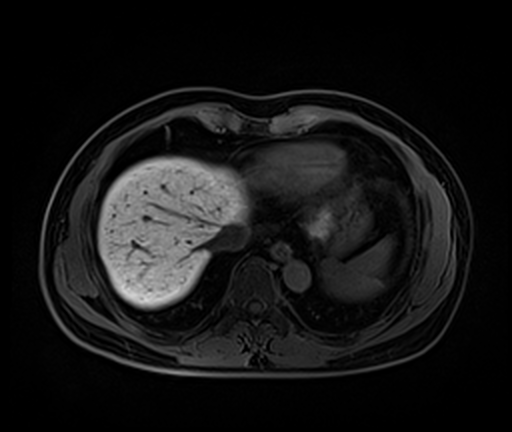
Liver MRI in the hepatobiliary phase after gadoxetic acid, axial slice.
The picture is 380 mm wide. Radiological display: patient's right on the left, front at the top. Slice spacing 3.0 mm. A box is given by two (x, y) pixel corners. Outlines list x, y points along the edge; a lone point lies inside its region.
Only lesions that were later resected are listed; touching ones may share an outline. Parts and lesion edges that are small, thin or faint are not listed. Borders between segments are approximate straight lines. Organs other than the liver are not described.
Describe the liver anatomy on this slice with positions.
S2 is seen at outline (186, 158) (210, 168) (227, 170) (241, 180) (247, 202) (247, 211) (243, 219) (223, 225) (218, 223) and box (308, 212)-(329, 235). S4: outline (152, 158) (185, 158) (217, 223) (221, 226) (219, 229) (192, 219) (177, 209) (116, 181) (130, 168). S7 is seen at outline (196, 250) (205, 250) (207, 261) (189, 289) (183, 295) (153, 307) (136, 305) (122, 297) (116, 291) (106, 267). S8 occupies outline (114, 182) (145, 194) (217, 231) (201, 249) (195, 251) (106, 265) (98, 249) (98, 224) (102, 204).